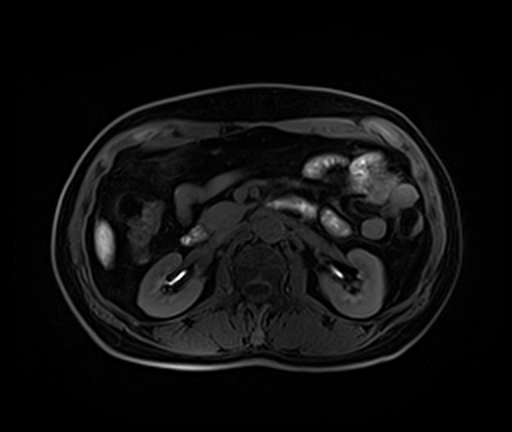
Gadoxetic acid (Gd-EOB-DTPA) enhanced liver MRI, hepatobiliary phase, axial image.
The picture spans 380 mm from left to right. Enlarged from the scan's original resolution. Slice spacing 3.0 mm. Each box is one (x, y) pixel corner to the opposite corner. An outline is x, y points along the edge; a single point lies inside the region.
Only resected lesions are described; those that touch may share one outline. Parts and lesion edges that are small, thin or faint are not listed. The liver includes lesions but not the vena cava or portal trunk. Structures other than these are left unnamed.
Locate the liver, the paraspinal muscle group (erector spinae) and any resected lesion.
The liver occupies (96, 224) to (111, 263). Right paraspinal muscle group (erector spinae): (154, 312) to (255, 351). The left paraspinal muscle group (erector spinae) occupies (270, 312) to (367, 349).
No resected lesion lies on this slice.